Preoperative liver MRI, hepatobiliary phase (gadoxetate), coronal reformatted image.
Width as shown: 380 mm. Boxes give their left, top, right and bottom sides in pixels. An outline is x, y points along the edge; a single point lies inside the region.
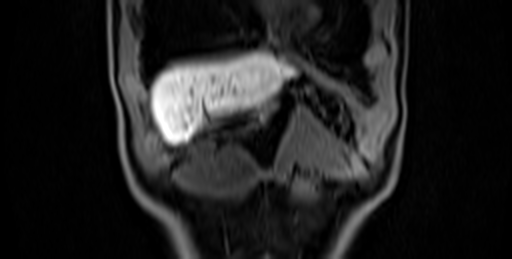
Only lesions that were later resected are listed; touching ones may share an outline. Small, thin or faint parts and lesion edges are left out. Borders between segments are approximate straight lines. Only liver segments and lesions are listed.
Segment 2 is seen at outline (248, 53) (271, 53) (273, 57) (289, 65) (293, 71) (290, 76) (222, 76) (226, 61) (246, 57). Segment 3 is seen at outline (221, 77) (283, 77) (283, 79) (260, 100) (257, 100) (255, 104) (251, 104) (249, 108) (233, 108) (231, 112) (208, 112) (206, 98) (212, 86). Segment 4 occupies outline (194, 61) (225, 61) (225, 67) (205, 98) (205, 108) (195, 128) (184, 137) (171, 137) (160, 128) (154, 116) (152, 90) (160, 74) (166, 69) (172, 69) (174, 65) (192, 65).
No lesion that was later resected is cut by this slice.